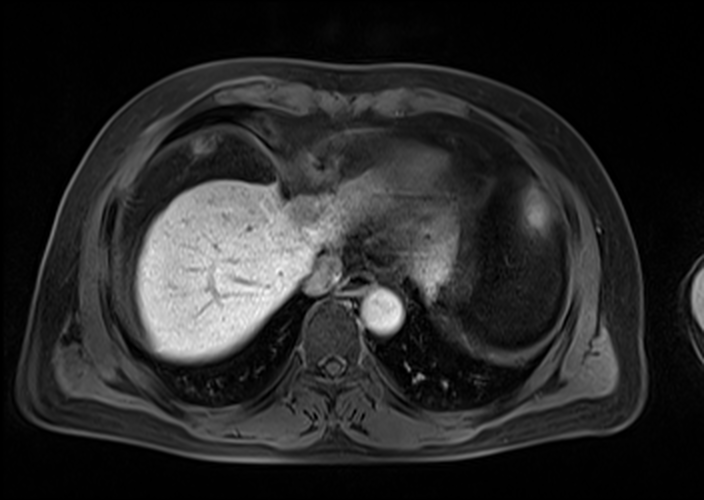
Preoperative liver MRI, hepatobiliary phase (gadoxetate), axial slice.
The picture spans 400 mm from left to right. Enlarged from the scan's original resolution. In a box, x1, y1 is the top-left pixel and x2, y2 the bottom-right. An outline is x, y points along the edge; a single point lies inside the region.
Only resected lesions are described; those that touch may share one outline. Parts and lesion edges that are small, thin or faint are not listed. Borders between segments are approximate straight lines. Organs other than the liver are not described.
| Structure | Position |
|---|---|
| segment II (left lateral section, superior) | (330, 217) and (432, 269) |
| segment IV (left medial section) | (295, 224) |
| segment VII (right posterior section, superior) | (192, 322) |
| segment VIII (right anterior section, superior) | (214, 234) |
| focal liver lesion | x1=286 y1=196 x2=323 y2=223; lying in segment IV, extending into segment II; 22 mm across on this slice; darker than the surrounding parenchyma |